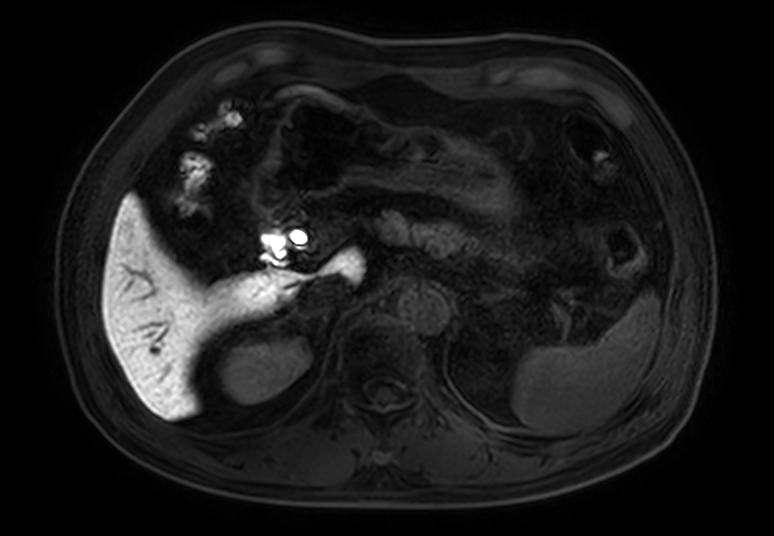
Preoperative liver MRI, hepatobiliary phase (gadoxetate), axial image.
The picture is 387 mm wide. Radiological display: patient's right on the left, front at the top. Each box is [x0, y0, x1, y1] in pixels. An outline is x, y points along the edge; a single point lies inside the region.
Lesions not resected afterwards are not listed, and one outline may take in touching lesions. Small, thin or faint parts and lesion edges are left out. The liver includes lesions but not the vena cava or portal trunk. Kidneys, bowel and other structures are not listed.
The liver lies at outline 134,192 139,194 147,225 163,251 202,288 211,288 220,280 244,272 257,274 270,268 290,274 297,272 303,278 301,287 295,293 290,291 279,307 261,315 220,323 201,340 187,374 193,411 179,419 150,413 140,403 110,349 102,313 110,240 120,210 and outline 342,254 357,254 359,256 359,261 363,266 363,273 359,276 359,279 346,279 332,269 332,264. Spleen: outline 646,296 659,304 651,353 641,366 635,387 607,417 575,431 540,431 518,417 518,370 530,354 540,348 595,346 636,300.
No lesion that was later resected is cut by this slice.